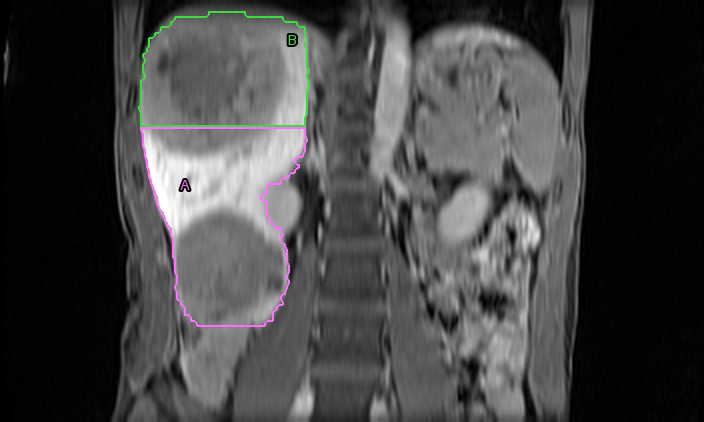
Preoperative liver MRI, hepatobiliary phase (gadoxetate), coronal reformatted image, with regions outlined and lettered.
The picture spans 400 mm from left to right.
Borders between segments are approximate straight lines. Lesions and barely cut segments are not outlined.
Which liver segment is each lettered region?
A: segment VI (right posterior section, inferior)
B: segment VII (right posterior section, superior)